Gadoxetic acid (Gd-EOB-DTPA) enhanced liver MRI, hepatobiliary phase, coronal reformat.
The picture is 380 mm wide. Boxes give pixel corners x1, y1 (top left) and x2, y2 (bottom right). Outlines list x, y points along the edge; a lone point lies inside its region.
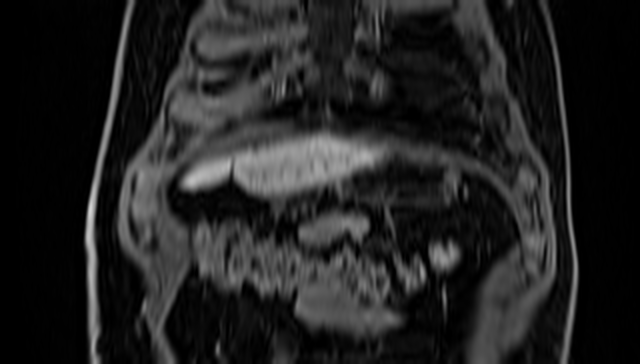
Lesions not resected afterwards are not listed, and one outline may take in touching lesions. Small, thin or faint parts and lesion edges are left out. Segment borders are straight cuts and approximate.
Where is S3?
x1=240 y1=182 x2=333 y2=196.
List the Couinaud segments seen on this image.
S2, S3 and S4.
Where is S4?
Outline 248,147 252,151 254,147 267,147 267,150 252,161 237,166 212,186 186,185 184,178 207,157 230,157 233,152 246,152.
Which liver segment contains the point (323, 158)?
S2.